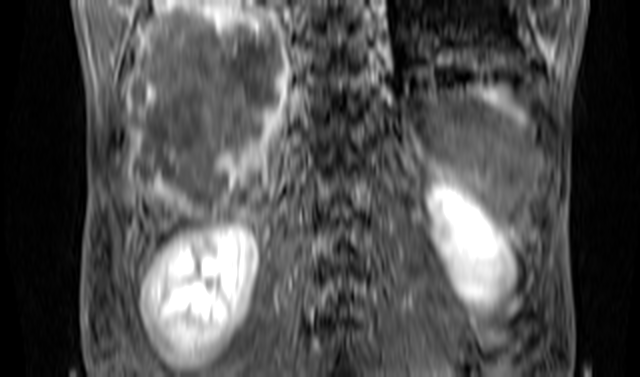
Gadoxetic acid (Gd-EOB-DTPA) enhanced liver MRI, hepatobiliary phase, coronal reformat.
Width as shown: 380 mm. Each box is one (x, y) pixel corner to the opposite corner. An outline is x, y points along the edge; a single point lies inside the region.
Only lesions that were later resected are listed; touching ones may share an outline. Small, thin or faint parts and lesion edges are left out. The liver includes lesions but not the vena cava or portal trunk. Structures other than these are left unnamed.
Liver: (126, 0) to (291, 217) and (482, 88) to (523, 117). The spleen occupies (410, 106) to (541, 235). The hepatic lesion lies at (128, 0) to (289, 217), longest diameter 137 mm here.